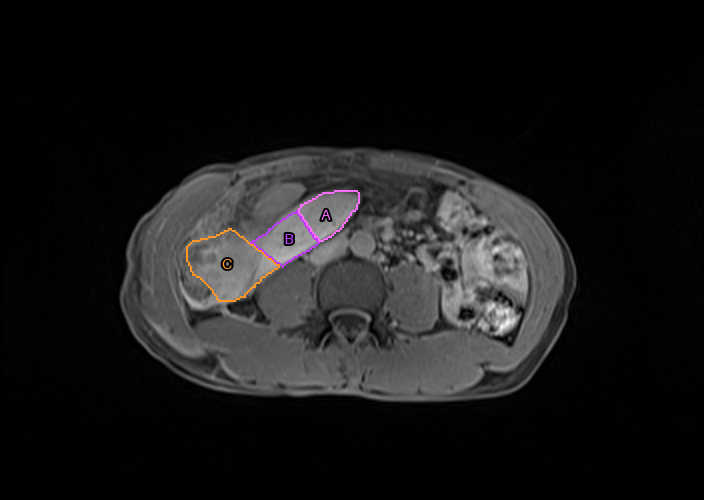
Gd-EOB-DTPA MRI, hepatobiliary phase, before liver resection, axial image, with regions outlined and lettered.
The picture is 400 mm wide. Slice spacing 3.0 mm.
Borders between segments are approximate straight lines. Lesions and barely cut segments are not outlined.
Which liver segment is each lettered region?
A: segment IV (left medial section)
B: segment V (right anterior section, inferior)
C: segment VI (right posterior section, inferior)